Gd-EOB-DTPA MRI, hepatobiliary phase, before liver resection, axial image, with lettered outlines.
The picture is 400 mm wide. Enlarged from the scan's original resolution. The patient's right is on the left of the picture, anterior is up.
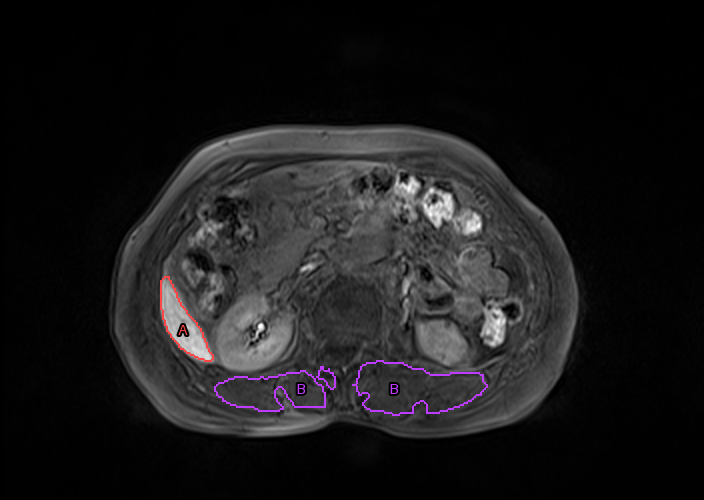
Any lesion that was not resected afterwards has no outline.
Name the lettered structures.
A: liver
B: back muscle group (paraspinal)